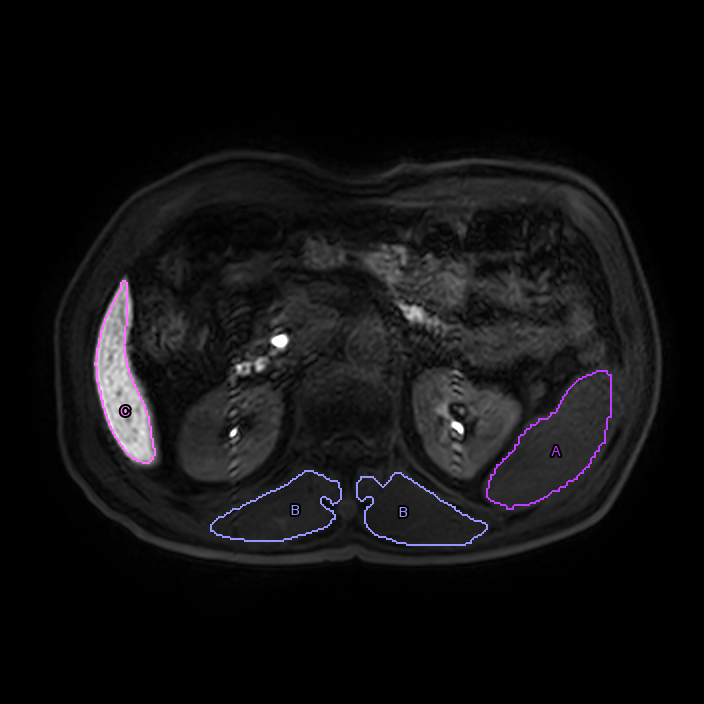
Preoperative liver MRI, hepatobiliary phase (gadoxetate), transverse slice, with regions outlined and lettered.
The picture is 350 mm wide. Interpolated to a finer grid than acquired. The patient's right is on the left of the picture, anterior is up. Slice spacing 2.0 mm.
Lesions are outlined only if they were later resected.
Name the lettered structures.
A: spleen
B: paraspinal muscle group
C: liver